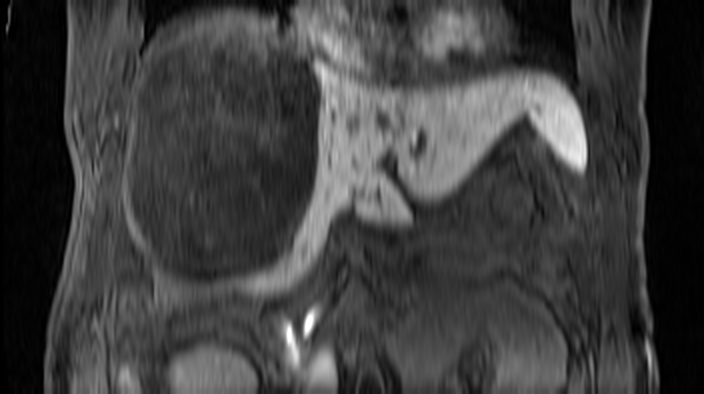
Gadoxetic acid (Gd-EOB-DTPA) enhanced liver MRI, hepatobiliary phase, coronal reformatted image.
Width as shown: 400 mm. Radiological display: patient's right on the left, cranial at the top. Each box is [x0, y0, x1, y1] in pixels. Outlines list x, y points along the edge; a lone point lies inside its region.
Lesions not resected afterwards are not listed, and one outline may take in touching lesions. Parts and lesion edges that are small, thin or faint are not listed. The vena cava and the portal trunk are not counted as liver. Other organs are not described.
{"liver": "outline 193,6 270,12 279,37 375,92 434,92 495,74 552,74 581,112 583,177 550,152 525,110 438,208 405,197 412,227 373,227 354,213 353,196 327,229 317,263 284,294 155,301 154,278 140,263 126,220 122,161 144,50 161,25", "hepatic lesion": "outline 195,31 268,31 275,49 298,49 321,81 315,201 291,257 245,284 256,301 185,301 182,294 159,294 132,226 126,195 128,143 146,56 160,55 169,43 182,43; measuring 162 mm on this slice; hypointense relative to the liver"}